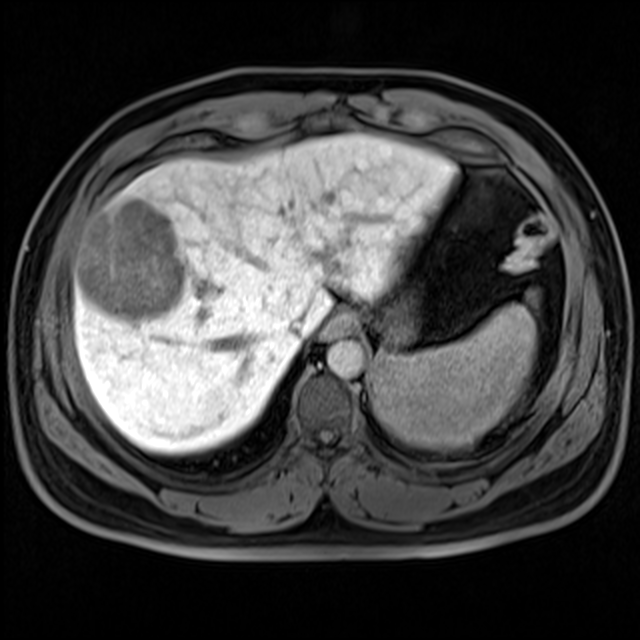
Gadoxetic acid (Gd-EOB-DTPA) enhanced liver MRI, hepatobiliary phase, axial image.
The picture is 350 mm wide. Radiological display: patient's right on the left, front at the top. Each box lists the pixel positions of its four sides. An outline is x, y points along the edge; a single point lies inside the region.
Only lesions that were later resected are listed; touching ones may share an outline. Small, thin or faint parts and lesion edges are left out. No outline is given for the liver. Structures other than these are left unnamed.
Anatomy and findings:
- Spleen: left=368, top=306, right=535, bottom=443
- Hepatic lesion: left=76, top=194, right=193, bottom=325; measuring 73 mm on this slice